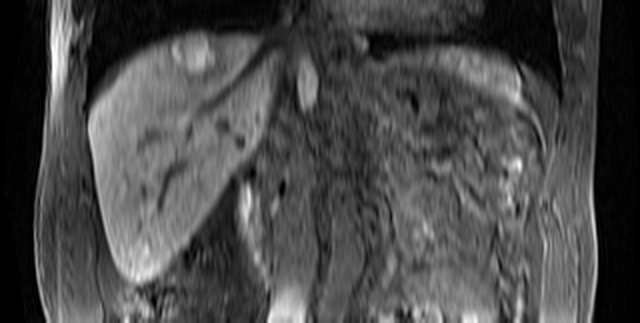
Preoperative liver MRI, hepatobiliary phase (gadoxetate), coronal reformatted image.
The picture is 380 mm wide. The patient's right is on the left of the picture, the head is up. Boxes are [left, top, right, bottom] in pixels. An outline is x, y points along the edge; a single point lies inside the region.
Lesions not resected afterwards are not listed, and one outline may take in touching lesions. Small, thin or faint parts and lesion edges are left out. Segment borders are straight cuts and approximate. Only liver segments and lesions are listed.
Segment I occupies outline 298,56 309,56 311,64 315,66 317,77 317,94 313,104 309,105 306,110 303,110 298,104 294,84 294,71. Segment II: outline 385,50 484,50 487,56 509,56 503,64 517,66 515,74 519,80 465,80 463,70 447,70 437,60 387,60. Segment III: outline 480,81 519,81 517,94 522,96 523,99 515,100 512,95 507,95 504,90 499,90 496,85 481,85. Segment V occupies outline 246,106 265,106 263,119 259,122 259,145 253,145 251,150 242,150 246,145 246,122 240,119 240,112. Segment VI occupies outline 95,106 245,106 239,112 239,119 243,121 241,155 235,157 215,200 187,240 171,253 160,272 154,272 144,282 133,282 131,277 125,277 110,251 88,134 88,122. Segment VII occupies outline 183,30 216,30 218,40 227,40 229,35 246,35 248,40 257,41 259,54 267,56 267,64 255,77 245,105 96,105 139,50 149,50 159,40 171,40 173,35 180,35. Segment VIII is seen at outline 268,61 271,61 271,79 269,82 269,94 267,97 267,104 266,105 246,105 246,102 256,77 260,74 260,71 264,71 266,69. The liver lesion is seen at [168, 30, 223, 75], in segment VII, 35 mm across on this slice.